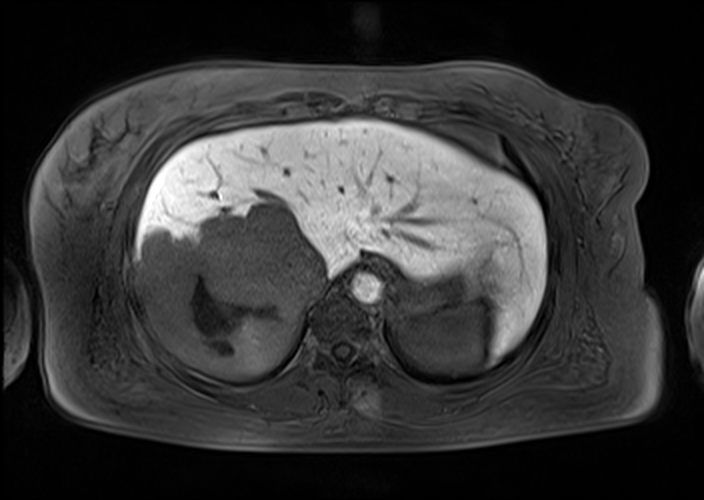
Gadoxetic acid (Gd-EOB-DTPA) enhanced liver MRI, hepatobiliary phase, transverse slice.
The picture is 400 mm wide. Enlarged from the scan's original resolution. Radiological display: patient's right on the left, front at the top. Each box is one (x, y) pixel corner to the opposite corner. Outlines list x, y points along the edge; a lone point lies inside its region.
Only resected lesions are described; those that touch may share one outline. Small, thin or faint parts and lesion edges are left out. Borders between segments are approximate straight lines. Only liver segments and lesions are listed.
Segment I is seen at outline 324,232 339,232 347,236 357,248 357,257 335,277 326,277 323,285 320,285 320,274 326,277 326,262 312,245 310,238. Segment II is seen at outline 358,116 435,134 509,172 535,194 543,210 547,240 545,291 535,319 505,353 494,353 502,302 485,259 472,257 433,275 412,275 387,253 356,245 348,237. Segment IV lies at outline 336,116 357,116 359,120 349,229 347,235 324,231 310,237 307,243 293,225 196,139 248,124. Segment VII lies at outline 138,218 307,248 315,260 321,289 301,306 299,329 283,359 253,377 222,377 188,365 162,345 148,327 132,279. Segment VIII is seen at outline 194,138 293,226 305,238 307,247 138,217 142,196 156,172 180,146. The liver lesion occupies outline 256,204 275,204 289,214 325,281 299,308 299,329 281,361 253,377 222,377 182,359 158,335 136,293 132,264 142,236 154,226 167,230 170,238 193,236 200,224 243,216, lying in segment VII, partly also segment VIII, longest diameter 107 mm here, hypointense relative to the liver.